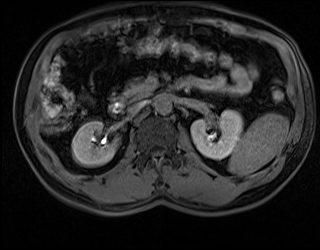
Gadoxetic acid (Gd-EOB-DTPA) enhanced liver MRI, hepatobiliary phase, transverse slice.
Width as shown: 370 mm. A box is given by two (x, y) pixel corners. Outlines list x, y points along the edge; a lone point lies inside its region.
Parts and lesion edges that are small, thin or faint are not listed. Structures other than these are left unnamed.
The spleen occupies (230, 116)-(286, 173). Right paraspinal muscle group (erector spinae): (83, 165)-(156, 202). The left paraspinal muscle group (erector spinae) lies at (162, 167)-(242, 201).